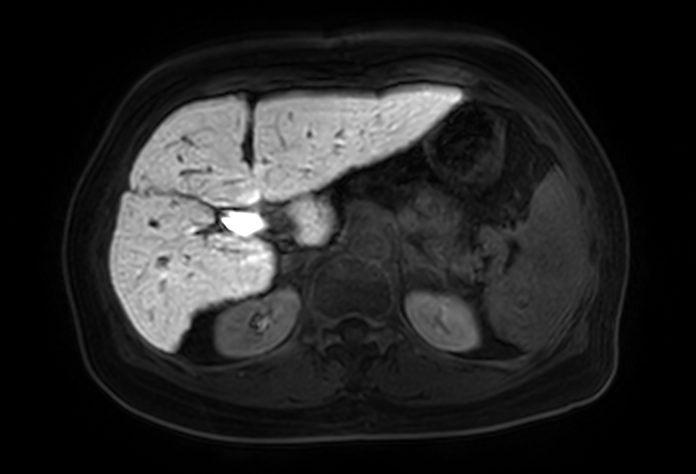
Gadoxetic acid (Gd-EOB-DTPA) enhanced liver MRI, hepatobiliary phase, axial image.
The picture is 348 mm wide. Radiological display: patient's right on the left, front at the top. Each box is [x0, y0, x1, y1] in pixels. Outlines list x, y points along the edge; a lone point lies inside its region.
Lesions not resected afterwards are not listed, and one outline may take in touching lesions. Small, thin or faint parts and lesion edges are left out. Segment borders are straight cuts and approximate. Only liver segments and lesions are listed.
Couinaud segment I: [290, 200, 333, 243]. Couinaud segment III lies at [252, 86, 463, 201]. Couinaud segment IV occupies outline 236,94 249,100 241,149 243,161 255,172 261,197 251,207 216,207 158,126 190,102. Couinaud segment V occupies outline 156,130 215,206 211,208 215,221 199,231 259,236 273,248 269,259 110,261 120,198 126,192 138,191 130,187 132,168. Couinaud segment VI: [110, 260, 271, 349].